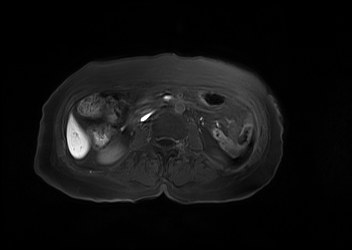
Preoperative liver MRI, hepatobiliary phase (gadoxetate), transverse slice.
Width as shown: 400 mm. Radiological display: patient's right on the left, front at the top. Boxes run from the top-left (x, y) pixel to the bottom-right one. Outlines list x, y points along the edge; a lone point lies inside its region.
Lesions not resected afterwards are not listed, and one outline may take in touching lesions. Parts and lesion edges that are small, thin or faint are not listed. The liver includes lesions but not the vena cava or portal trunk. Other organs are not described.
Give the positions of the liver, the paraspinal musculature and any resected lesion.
Liver: (67, 113) to (88, 157). Right paraspinal musculature: (123, 173). The left paraspinal musculature is seen at (181, 174).